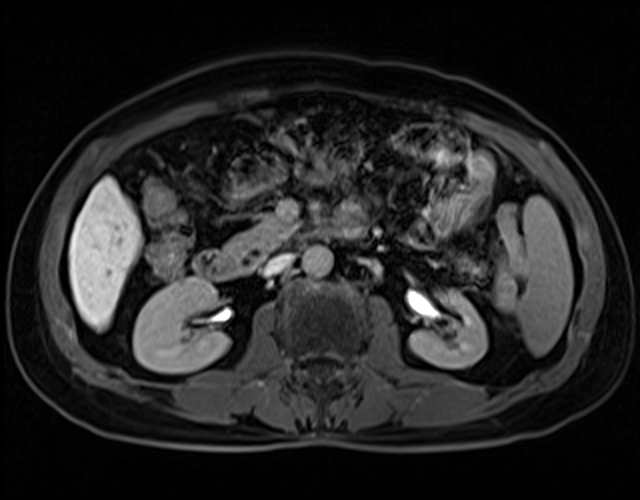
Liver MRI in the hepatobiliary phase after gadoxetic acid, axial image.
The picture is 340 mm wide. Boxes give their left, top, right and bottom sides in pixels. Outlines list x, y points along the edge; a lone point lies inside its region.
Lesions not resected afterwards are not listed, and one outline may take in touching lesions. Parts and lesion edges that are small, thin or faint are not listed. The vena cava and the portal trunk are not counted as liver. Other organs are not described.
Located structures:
- Liver: outline (104, 178) (115, 182) (133, 210) (139, 226) (139, 245) (125, 270) (107, 323) (94, 327) (86, 321) (74, 297) (70, 246) (76, 220) (88, 196)
- Spleen: outline (534, 200) (547, 204) (555, 214) (569, 264) (565, 321) (557, 337) (543, 351) (536, 351) (528, 343) (520, 313) (534, 275) (534, 256) (524, 219) (526, 206)
- Right paraspinal muscle group: outline (244, 382) (265, 382) (277, 388) (280, 396) (307, 396) (317, 408) (317, 425) (309, 417) (302, 425) (298, 417) (290, 433) (253, 411) (232, 413) (229, 421) (194, 419) (174, 403) (176, 388) (217, 386) (231, 394)
- Left paraspinal muscle group: outline (364, 376) (394, 390) (463, 384) (475, 388) (483, 403) (439, 425) (404, 425) (401, 417) (394, 419) (398, 413) (394, 409) (387, 421) (353, 433) (345, 417) (334, 427) (334, 416) (328, 417) (330, 404) (357, 388)
This slice passes through no resected lesion.